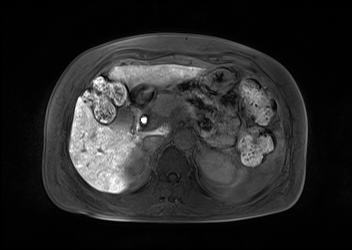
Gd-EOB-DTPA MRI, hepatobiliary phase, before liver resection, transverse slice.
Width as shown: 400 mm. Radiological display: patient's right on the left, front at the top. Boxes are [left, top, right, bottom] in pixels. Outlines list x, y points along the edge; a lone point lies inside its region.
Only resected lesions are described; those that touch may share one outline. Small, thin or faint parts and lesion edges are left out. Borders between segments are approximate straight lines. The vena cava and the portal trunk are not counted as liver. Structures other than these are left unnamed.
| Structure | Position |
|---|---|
| liver | outline 79,97 81,98 83,103 85,103 91,109 92,115 103,127 107,127 122,134 130,134 135,138 137,152 125,165 124,176 130,181 130,184 124,192 107,193 98,191 80,175 70,158 69,138 72,129 72,118 and outline 160,64 190,65 203,67 205,70 193,78 174,81 163,85 144,82 132,88 129,88 119,79 110,79 108,77 110,70 114,66 and outline 164,124 166,124 169,127 169,131 167,133 167,134 165,136 164,136 163,135 159,135 158,134 149,134 148,135 145,135 143,133 143,132 148,132 151,130 155,130 157,128 158,128 160,126 161,126 |
| spleen | outline 259,175 263,175 264,176 270,175 271,178 269,179 261,187 261,189 258,193 248,194 247,193 247,185 250,184 |
No lesion that was later resected is cut by this slice.